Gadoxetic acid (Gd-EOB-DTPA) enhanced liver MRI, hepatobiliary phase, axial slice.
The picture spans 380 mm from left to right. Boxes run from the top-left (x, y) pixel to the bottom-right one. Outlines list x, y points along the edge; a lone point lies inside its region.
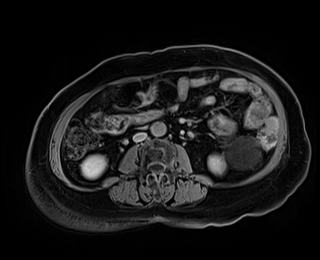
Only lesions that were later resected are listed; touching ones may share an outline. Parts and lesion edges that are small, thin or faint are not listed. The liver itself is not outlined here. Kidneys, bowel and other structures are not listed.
{"right back muscle group (paraspinal)": "(110, 180) to (151, 205)", "left back muscle group (paraspinal)": "(162, 179) to (206, 205)"}